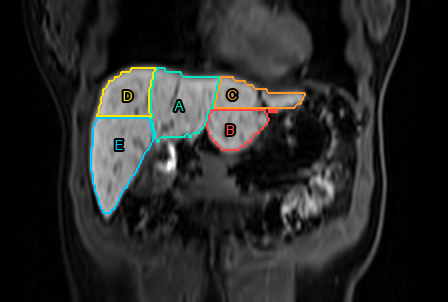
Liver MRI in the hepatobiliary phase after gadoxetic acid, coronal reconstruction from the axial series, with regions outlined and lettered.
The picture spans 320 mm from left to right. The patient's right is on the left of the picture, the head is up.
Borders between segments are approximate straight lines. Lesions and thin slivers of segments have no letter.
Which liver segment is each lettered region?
A: segment IV
B: segment III
C: segment II
D: segment VIII
E: segment V